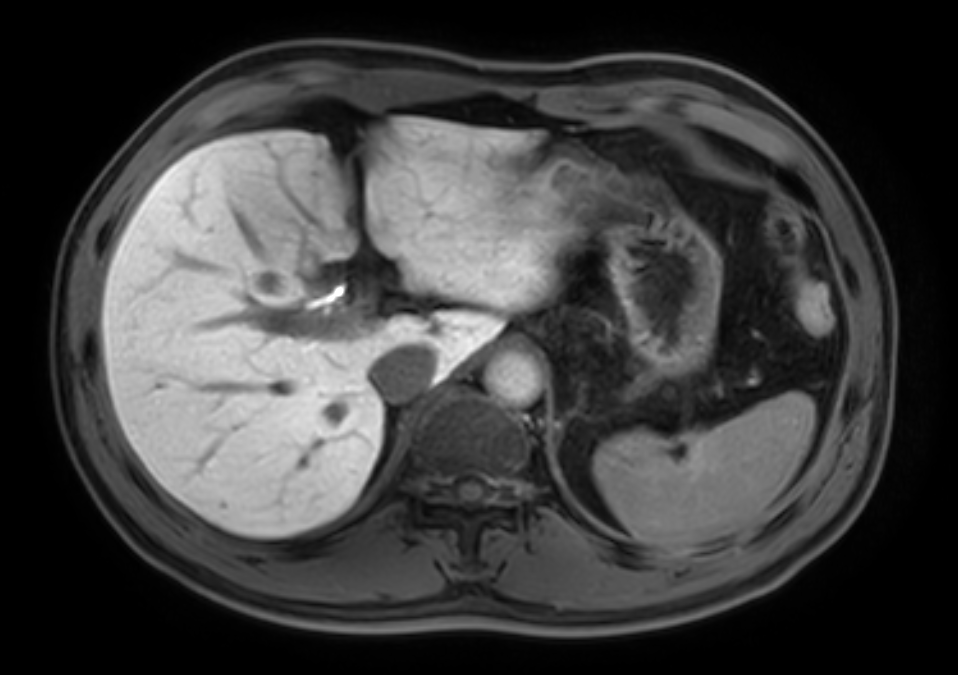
Hepatobiliary-phase MRI of the liver with Gd-EOB-DTPA, axial slice.
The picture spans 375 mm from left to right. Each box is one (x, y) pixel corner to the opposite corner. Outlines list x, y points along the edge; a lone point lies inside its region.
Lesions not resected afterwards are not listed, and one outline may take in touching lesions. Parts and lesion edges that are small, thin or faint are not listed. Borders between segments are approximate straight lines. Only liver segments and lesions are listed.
{"segment I (caudate lobe)": "outline 452,307 491,310 499,317 501,327 494,337 445,376 437,376 435,357 424,346 407,345 383,351 378,345 376,334 390,319 400,315 425,317", "segment III (left lateral section, inferior)": "outline 400,117 526,134 527,145 507,161 523,182 552,189 561,166 587,173 592,193 566,200 544,282 530,299 495,310 454,299 414,282 376,243 367,179", "segment IV (left medial section)": "outline 283,130 326,141 349,190 346,220 355,243 348,255 306,266 174,166 218,140", "segment V (right anterior section, inferior)": "outline 173,166 306,267 298,271 299,296 267,307 262,328 303,341 351,341 375,335 382,352 368,368 366,380 113,396 104,334 110,269 142,203", "segment VI (right posterior section, inferior)": "outline 362,381 381,407 379,446 363,484 334,517 278,536 228,529 169,491 134,448 113,398", "focal liver lesion": "outline 561,166 577,166 587,173 592,182 592,193 588,199 573,203 554,190 552,175; in segment III; measuring 18 mm on this slice; hypointense to the surrounding liver"}